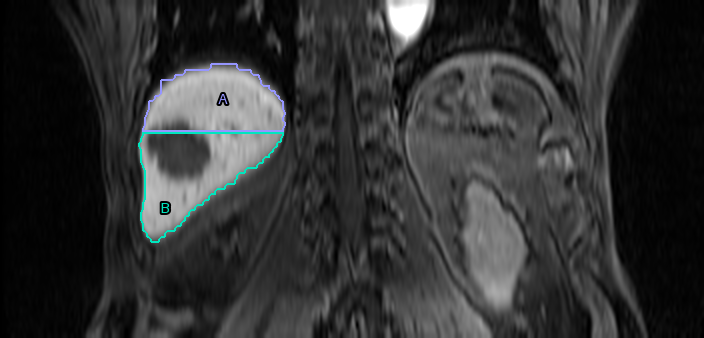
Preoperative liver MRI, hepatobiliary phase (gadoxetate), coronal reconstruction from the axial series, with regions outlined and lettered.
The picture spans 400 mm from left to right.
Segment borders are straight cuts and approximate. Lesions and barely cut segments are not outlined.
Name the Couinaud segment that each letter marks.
A: S7
B: S6